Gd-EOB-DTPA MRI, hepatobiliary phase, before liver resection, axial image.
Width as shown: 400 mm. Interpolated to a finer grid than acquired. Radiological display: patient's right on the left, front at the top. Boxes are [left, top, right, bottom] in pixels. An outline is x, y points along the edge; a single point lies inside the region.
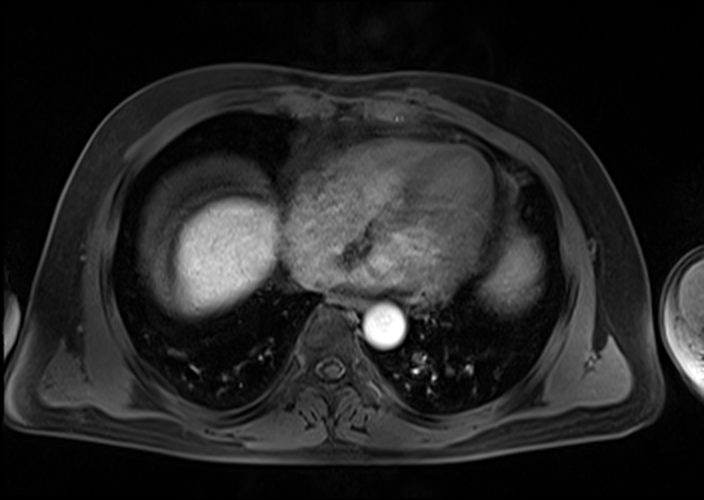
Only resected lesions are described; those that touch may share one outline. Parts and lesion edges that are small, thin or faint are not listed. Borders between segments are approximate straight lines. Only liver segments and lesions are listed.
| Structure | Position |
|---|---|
| segment VII | outline 178,294 239,294 239,295 235,299 232,299 231,301 228,301 227,303 222,303 221,305 218,305 217,307 190,307 189,305 184,305 183,303 180,303 178,301 |
| segment VIII | outline 218,200 243,200 265,212 275,228 267,271 259,283 245,293 178,293 176,254 184,226 190,218 |
No resected lesion lies on this slice.